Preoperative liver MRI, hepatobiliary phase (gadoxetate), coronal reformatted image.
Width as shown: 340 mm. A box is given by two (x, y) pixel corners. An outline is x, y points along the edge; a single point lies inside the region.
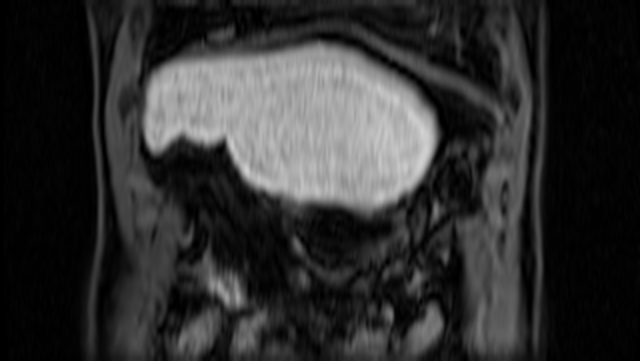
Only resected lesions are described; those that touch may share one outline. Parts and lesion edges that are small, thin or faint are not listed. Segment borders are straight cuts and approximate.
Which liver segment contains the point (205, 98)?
S4.
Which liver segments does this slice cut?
S2, S3 and S4.